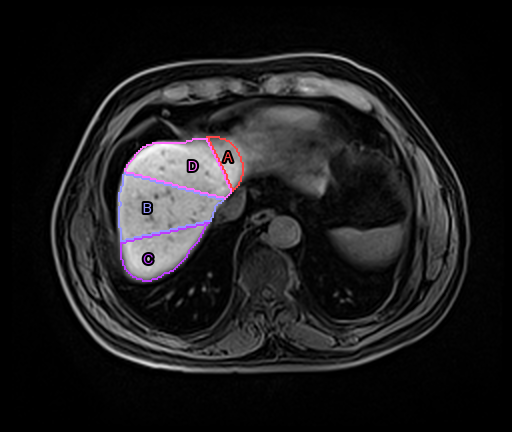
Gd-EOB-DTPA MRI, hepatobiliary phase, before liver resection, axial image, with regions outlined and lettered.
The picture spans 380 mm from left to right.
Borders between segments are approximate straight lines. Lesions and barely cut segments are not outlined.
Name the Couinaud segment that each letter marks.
A: Couinaud segment II
B: Couinaud segment VIII
C: Couinaud segment VII
D: Couinaud segment IV